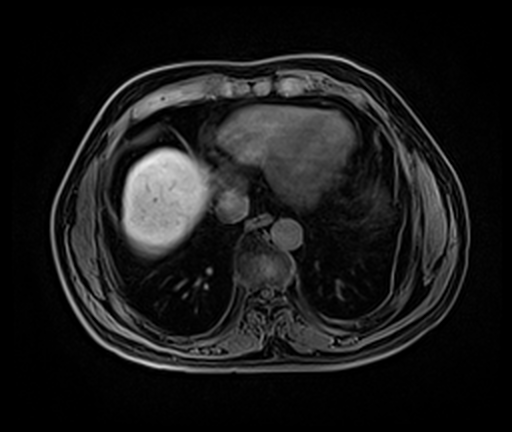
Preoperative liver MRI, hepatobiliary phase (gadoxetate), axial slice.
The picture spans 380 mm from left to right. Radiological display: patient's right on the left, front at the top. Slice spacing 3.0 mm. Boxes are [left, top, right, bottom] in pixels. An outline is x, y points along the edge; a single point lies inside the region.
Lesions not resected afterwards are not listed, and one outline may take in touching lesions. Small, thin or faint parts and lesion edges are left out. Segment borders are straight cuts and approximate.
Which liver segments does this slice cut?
Segments 4, 7 and 8.
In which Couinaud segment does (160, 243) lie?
Segment 7.
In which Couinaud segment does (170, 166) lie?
Segment 4.
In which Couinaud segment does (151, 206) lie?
Segment 8.